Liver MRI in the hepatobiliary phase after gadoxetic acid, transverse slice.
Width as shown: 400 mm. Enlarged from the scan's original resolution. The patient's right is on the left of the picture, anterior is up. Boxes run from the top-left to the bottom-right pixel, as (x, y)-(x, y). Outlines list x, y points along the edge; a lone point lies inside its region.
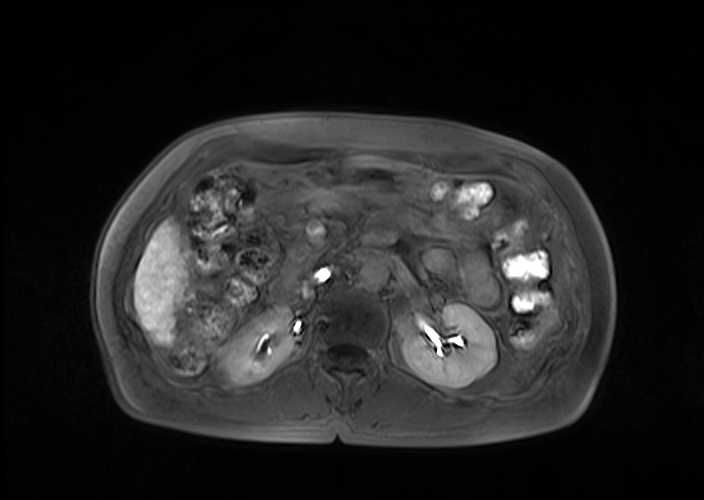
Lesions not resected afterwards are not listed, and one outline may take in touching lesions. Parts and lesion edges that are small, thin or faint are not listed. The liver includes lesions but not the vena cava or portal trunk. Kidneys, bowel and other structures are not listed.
Liver: (136, 222)-(185, 341). Right paraspinal muscle group: (297, 394). The left paraspinal muscle group is seen at (398, 401).